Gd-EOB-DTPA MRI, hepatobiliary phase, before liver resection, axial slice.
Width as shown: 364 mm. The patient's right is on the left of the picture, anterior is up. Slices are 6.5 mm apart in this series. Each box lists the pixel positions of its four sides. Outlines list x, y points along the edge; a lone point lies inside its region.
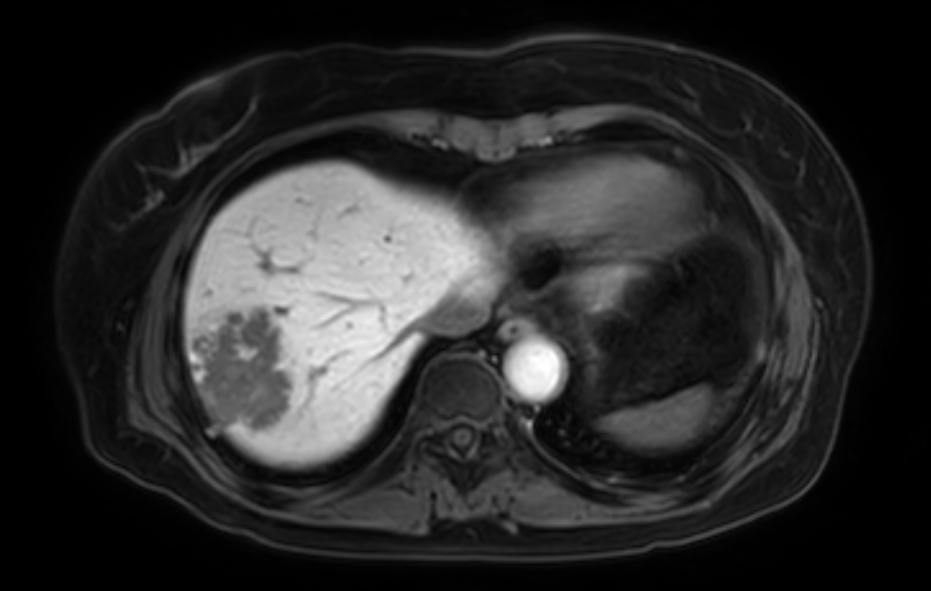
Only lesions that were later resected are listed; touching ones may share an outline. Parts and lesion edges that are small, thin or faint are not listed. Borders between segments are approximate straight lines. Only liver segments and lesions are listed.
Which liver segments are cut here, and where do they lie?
Segment 2 occupies outline (365, 168) (391, 185) (448, 198) (474, 214) (501, 252) (502, 285) (488, 294) (458, 291) (431, 312) (417, 307). Segment 4: outline (328, 160) (364, 167) (415, 306) (204, 231) (253, 184) (298, 165). Segment 7 occupies outline (420, 332) (429, 335) (371, 433) (342, 457) (311, 467) (272, 466) (238, 451) (197, 390) (198, 383). Segment 8 is seen at outline (204, 232) (429, 313) (419, 332) (195, 383) (185, 355) (185, 292) (191, 260). The focal liver lesion occupies outline (255, 305) (265, 306) (282, 330) (283, 351) (274, 368) (286, 369) (294, 386) (284, 420) (248, 436) (240, 420) (224, 424) (209, 412) (195, 377) (191, 345) (200, 334) (216, 329) (229, 313), lying in segments 7 and 8, longest diameter 52 mm here, hypointense to the surrounding liver.